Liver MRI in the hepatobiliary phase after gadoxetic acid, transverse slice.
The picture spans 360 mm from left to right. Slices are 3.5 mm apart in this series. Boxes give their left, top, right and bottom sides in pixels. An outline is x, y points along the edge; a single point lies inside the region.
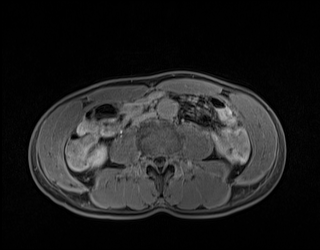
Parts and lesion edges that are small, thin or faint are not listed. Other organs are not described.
{"right paraspinal muscle group (erector spinae)": "outline (140, 179) (151, 181) (154, 185) (156, 194) (155, 199) (151, 203) (145, 204) (141, 207) (133, 208) (127, 205) (119, 207) (104, 206) (97, 204) (91, 196) (92, 192) (106, 186) (109, 183) (126, 181) (137, 183)", "left paraspinal muscle group (erector spinae)": "outline (185, 175) (189, 175) (192, 178) (196, 176) (215, 177) (228, 186) (229, 192) (223, 202) (217, 205) (198, 204) (184, 206) (170, 202) (167, 199) (167, 190) (170, 181) (176, 178) (183, 178)"}